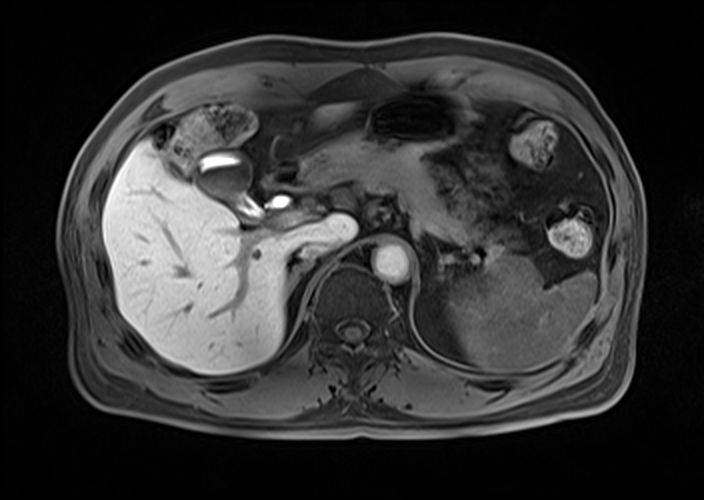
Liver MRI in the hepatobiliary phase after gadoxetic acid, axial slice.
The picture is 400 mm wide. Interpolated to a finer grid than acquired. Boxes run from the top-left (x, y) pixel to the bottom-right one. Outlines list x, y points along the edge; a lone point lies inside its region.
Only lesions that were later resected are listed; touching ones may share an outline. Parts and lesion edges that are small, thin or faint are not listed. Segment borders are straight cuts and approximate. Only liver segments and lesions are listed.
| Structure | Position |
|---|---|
| segment I | outline 330,214 347,214 350,218 353,218 357,222 357,235 354,235 351,241 341,245 306,243 294,247 290,239 290,230 308,224 317,224 325,220 |
| segment V | outline 142,140 151,140 161,165 168,172 184,182 197,184 210,198 225,204 237,216 239,229 244,234 289,234 295,249 285,263 114,279 102,237 102,210 120,166 |
| segment VI | outline 264,264 285,264 285,333 277,351 267,361 239,373 200,375 164,359 122,317 116,305 114,280 |
No lesion that was later resected is cut by this slice.